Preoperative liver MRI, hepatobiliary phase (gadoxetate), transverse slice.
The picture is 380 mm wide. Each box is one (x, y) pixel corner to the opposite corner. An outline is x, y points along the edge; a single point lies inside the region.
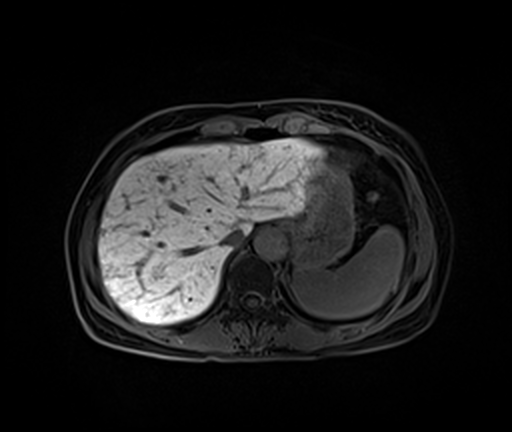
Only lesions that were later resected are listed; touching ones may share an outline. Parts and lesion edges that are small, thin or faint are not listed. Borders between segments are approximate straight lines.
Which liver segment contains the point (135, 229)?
Segment VIII.
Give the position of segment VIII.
Outline 114,186 221,224 231,228 231,231 217,245 102,271 98,240 102,233 104,208.
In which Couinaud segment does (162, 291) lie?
Segment VII.
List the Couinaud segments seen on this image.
Segments I, II, IV, VII and VIII.